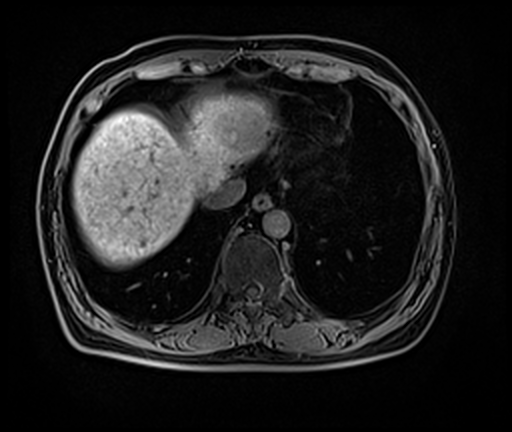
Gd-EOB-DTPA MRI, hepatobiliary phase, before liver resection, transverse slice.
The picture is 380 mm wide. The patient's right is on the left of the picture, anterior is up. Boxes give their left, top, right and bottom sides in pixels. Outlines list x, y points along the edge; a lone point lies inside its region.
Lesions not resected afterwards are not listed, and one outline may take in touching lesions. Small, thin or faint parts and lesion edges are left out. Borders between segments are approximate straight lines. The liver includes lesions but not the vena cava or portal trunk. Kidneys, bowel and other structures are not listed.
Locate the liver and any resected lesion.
The liver is seen at left=74, top=96, right=273, bottom=265. The liver lesion occupies left=216, top=106, right=263, bottom=153, in segment II, measuring 39 mm on this slice.